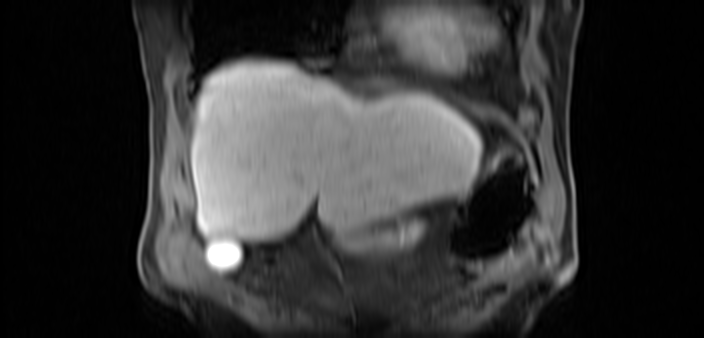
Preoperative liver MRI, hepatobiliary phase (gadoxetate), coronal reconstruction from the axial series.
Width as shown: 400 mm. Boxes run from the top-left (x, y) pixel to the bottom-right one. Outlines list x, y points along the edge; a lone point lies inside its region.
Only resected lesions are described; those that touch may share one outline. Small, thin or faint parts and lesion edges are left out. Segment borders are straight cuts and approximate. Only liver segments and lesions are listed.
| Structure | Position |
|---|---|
| Couinaud segment II | (346, 95) to (477, 142) |
| Couinaud segment III | (318, 142) to (479, 231) |
| Couinaud segment IV | outline 231,63 292,63 301,74 328,79 365,106 331,159 319,194 295,230 285,233 284,242 211,237 198,220 194,164 204,162 220,117 230,114 224,91 216,88 216,74 |
| Couinaud segment VIII | outline 213,74 215,74 215,88 223,91 223,98 227,101 229,114 219,117 219,130 216,136 209,138 209,146 205,149 205,152 194,152 194,138 200,120 200,101 208,80 |
This slice passes through no resected lesion.